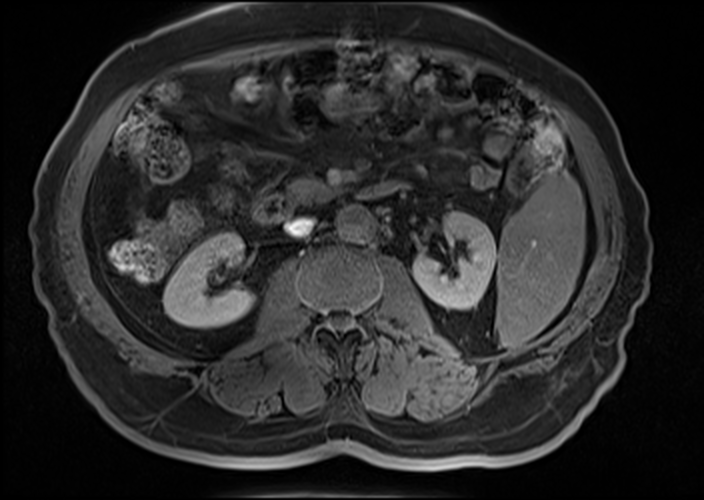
Gadoxetic acid (Gd-EOB-DTPA) enhanced liver MRI, hepatobiliary phase, axial image.
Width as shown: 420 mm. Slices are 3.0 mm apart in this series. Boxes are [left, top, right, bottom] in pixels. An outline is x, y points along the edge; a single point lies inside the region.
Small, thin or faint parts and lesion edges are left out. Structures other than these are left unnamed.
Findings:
- Spleen: [500, 178, 583, 341]
- Right paraspinal muscle group: [210, 344, 331, 417]
- Left paraspinal muscle group: [356, 338, 475, 421]